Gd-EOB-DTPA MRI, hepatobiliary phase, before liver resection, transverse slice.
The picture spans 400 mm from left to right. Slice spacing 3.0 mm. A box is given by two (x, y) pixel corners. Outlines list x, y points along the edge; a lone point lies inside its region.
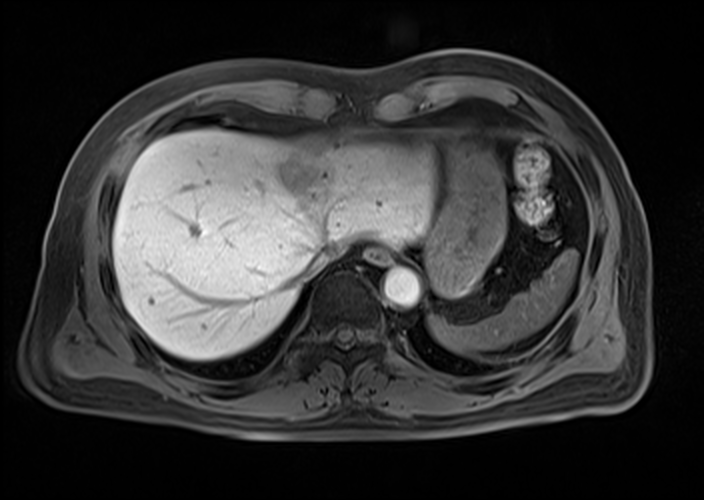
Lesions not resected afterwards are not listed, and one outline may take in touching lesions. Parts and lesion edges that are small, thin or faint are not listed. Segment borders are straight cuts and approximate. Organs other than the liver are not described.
{"segment 2": "(387, 192)", "segment 4": "(285, 185)", "segment 7": "(205, 323)", "segment 8": "(169, 234)", "lesion": "(276, 154)-(317, 193) and (298, 130)-(325, 153); in segment 4; longest diameter 24 mm here (largest piece); hypointense to the surrounding liver"}